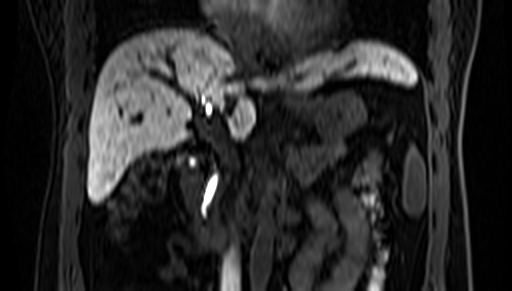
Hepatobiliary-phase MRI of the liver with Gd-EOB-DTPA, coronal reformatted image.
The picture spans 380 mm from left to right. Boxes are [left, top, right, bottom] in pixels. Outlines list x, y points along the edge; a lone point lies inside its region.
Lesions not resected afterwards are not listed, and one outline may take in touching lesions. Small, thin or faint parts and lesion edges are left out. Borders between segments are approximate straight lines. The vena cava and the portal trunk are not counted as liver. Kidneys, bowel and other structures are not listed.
The liver occupies outline 153,28 190,28 223,49 233,65 225,79 245,86 255,106 255,124 238,140 230,136 228,128 228,118 236,107 232,92 211,96 202,88 192,92 183,88 189,110 183,126 185,136 168,149 150,149 128,161 109,192 93,201 88,192 88,162 98,77 119,44 and outline 353,44 386,44 389,49 395,49 409,61 415,73 413,83 401,84 385,72 360,72 358,76 345,76 343,72 334,72 332,76 326,76 312,88 297,88 294,80 289,80 285,72 278,71 292,69 308,57 320,57 322,53 344,53. The spleen is seen at outline 412,150 417,150 423,162 423,204 419,217 408,217 410,211 404,192 408,158.